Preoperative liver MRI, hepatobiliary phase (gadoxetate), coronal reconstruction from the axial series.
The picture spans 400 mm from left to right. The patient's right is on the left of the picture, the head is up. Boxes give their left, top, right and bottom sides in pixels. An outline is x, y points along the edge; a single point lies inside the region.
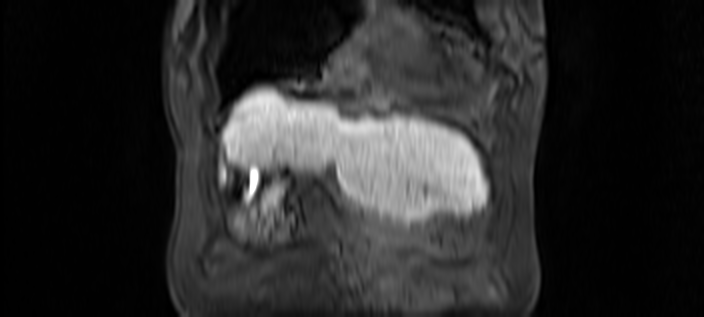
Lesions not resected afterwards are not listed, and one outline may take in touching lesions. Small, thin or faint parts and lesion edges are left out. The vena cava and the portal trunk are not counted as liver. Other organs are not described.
{"liver": "left=224, top=85, right=489, bottom=221"}
This slice passes through no resected lesion.